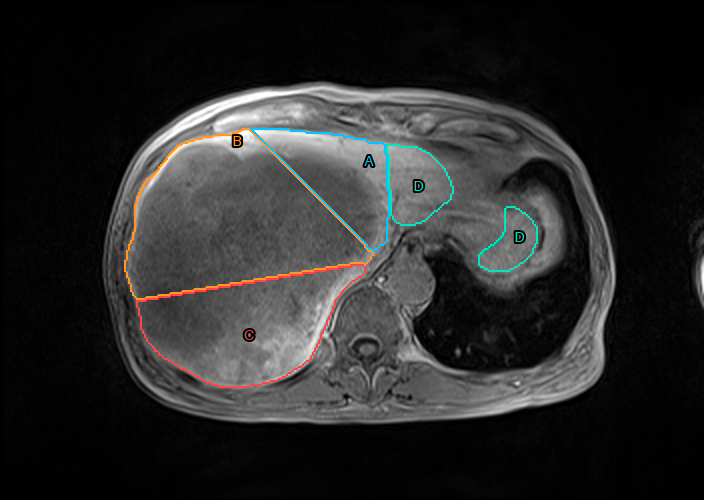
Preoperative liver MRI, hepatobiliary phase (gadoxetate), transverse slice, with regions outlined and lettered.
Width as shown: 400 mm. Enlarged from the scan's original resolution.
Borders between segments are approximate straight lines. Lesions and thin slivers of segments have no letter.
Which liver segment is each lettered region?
A: segment IV
B: segment VIII
C: segment VII
D: segment II